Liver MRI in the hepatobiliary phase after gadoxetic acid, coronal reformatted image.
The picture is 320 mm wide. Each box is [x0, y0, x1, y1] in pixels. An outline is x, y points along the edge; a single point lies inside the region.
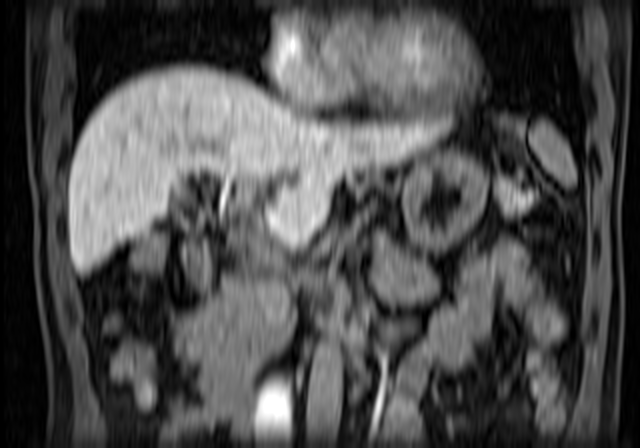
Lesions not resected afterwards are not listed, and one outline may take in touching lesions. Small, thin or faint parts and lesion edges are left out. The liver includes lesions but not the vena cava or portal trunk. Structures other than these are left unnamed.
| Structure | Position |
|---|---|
| liver | outline 157,63 234,70 285,112 306,112 325,126 452,119 455,131 417,153 414,167 345,167 329,190 327,222 308,244 281,244 266,222 266,204 280,194 276,181 185,181 151,218 150,237 119,237 92,272 79,272 68,229 76,141 105,91 |
| spleen | outline 535,119 546,119 549,131 556,133 557,138 564,140 569,148 567,159 571,162 575,180 569,183 568,188 564,181 557,181 554,174 548,173 544,162 534,152 530,134 534,131 |